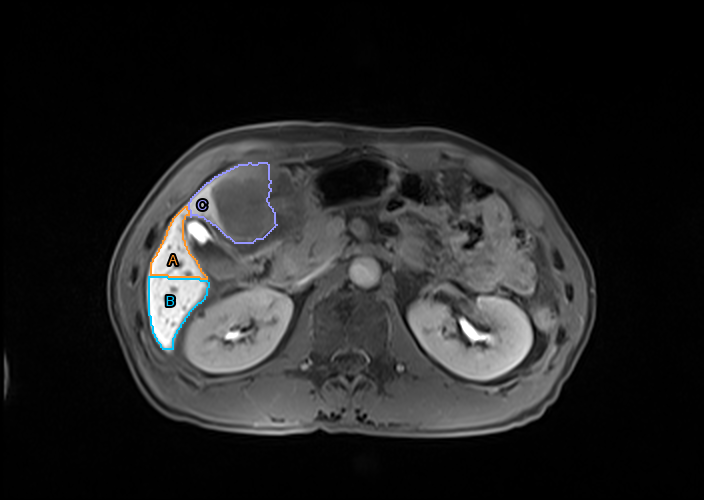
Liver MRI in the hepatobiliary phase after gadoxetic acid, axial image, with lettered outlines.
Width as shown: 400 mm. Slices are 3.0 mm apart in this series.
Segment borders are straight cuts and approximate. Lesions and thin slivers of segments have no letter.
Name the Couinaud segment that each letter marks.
A: Couinaud segment V
B: Couinaud segment VI
C: Couinaud segment IV